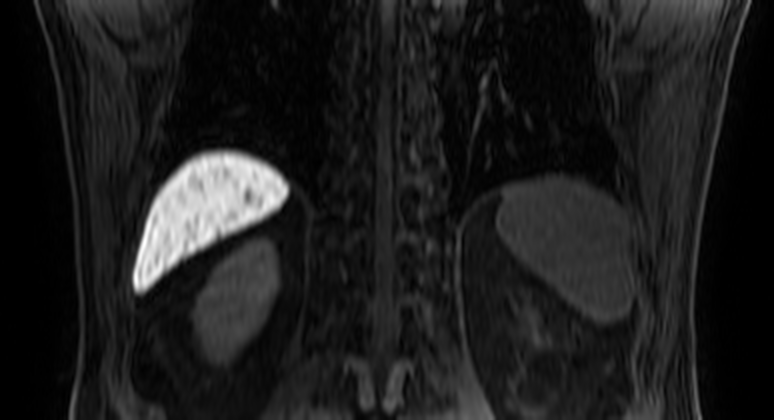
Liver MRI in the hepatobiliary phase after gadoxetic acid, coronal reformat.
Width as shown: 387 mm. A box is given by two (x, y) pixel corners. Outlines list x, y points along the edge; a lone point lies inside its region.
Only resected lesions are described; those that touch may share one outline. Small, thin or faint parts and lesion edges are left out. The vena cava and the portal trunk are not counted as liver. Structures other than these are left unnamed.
The liver lies at outline (211, 152) (252, 156) (274, 168) (285, 181) (279, 202) (262, 215) (191, 251) (136, 290) (130, 277) (152, 201) (160, 194) (162, 185) (170, 184) (191, 160). The spleen occupies (496, 180)-(631, 323).
No lesion that was later resected is cut by this slice.